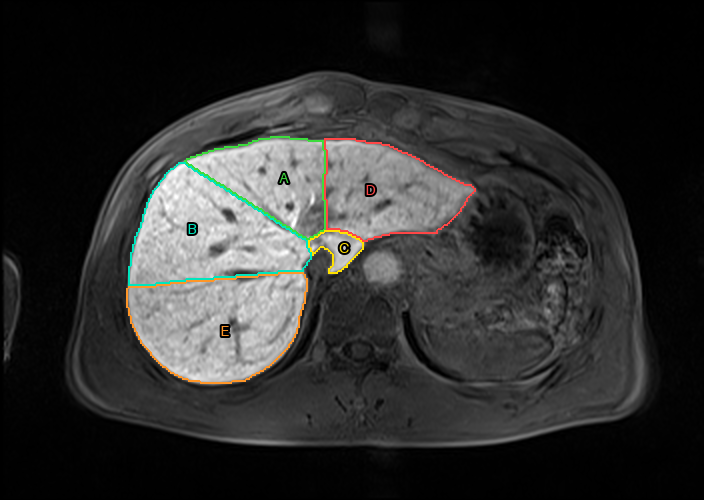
Liver MRI in the hepatobiliary phase after gadoxetic acid, axial image, with regions outlined and lettered.
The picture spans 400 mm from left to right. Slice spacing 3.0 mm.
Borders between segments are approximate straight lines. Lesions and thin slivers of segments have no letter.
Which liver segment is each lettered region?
A: Couinaud segment IV
B: Couinaud segment VIII
C: Couinaud segment I
D: Couinaud segment II
E: Couinaud segment VII